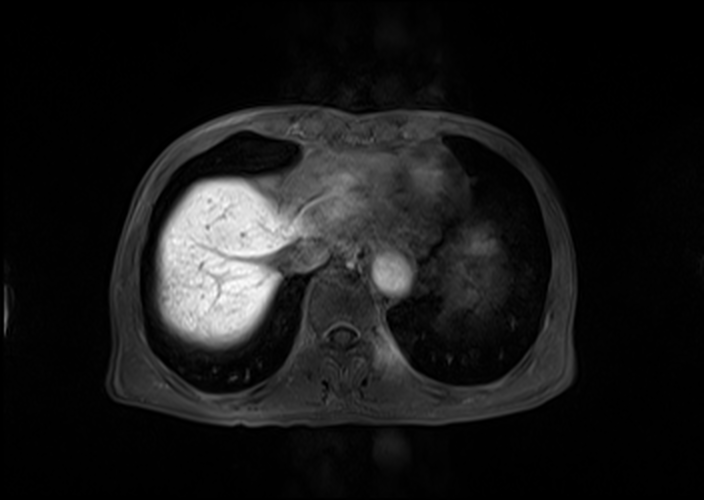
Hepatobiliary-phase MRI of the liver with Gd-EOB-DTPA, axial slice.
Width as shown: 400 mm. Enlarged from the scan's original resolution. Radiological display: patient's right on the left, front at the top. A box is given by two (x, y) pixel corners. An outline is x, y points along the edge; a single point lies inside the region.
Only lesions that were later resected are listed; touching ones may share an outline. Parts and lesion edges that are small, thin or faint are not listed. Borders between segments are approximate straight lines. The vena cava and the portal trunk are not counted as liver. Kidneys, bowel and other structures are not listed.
The liver lies at outline (230, 178) (243, 180) (257, 190) (287, 218) (295, 235) (273, 254) (273, 267) (281, 277) (261, 317) (247, 335) (225, 345) (198, 345) (176, 333) (162, 319) (158, 289) (160, 238) (170, 216) (196, 184).